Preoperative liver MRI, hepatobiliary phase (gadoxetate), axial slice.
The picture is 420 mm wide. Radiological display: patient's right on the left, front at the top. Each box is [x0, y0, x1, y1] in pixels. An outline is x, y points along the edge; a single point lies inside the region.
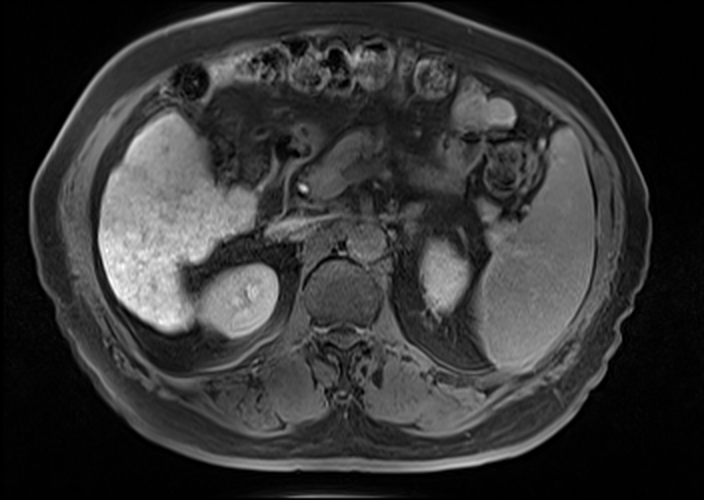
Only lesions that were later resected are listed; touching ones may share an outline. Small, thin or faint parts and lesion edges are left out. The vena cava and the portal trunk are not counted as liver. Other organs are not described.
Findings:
- Liver: outline 168,112 175,112 197,136 207,156 209,179 218,190 227,194 237,186 255,192 257,197 253,225 216,239 203,261 177,266 175,279 193,308 193,321 187,329 160,333 116,297 100,257 98,232 100,202 108,178 124,163 132,140 142,128
- Spleen: outline 558,132 569,132 575,138 589,190 593,241 589,242 583,291 549,341 527,359 500,363 484,351 480,335 482,278 502,246 520,233 524,218 532,213 540,188 546,183 548,154
- Right paraspinal muscle group (erector spinae): outline 288,354 301,358 310,370 325,366 335,372 335,381 323,394 325,409 265,429 230,419 216,401 212,382 237,374 245,378 248,390 257,392 262,378 250,375 248,368 269,366
- Left paraspinal muscle group (erector spinae): outline 360,360 375,362 371,381 378,388 382,368 397,360 415,366 438,388 475,388 487,396 487,405 431,429 374,419 362,403 366,390 354,377
No lesion that was later resected is cut by this slice.